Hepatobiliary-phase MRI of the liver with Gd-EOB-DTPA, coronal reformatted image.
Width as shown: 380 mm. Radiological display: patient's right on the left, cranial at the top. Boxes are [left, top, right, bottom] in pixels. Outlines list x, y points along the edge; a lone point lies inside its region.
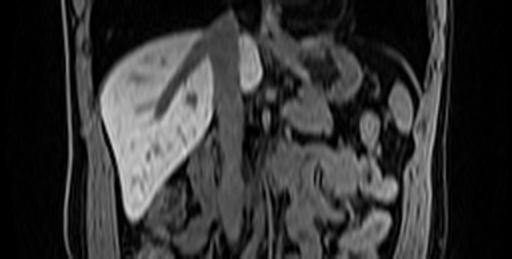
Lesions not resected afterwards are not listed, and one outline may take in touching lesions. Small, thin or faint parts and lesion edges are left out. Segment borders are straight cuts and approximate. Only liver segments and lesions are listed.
Segment I: [238, 32, 261, 92]. Segment V: outline 196,93 211,93 211,112 209,114 207,124 202,114 198,112 196,108 196,102 198,99. Segment VI is seen at [102, 93, 205, 218]. Segment VII is seen at [104, 32, 203, 92]. Segment VIII: outline 204,57 209,57 211,67 213,69 213,87 211,92 184,92 186,78 190,75 192,69 194,69 196,65 204,59.
This slice passes through no resected lesion.